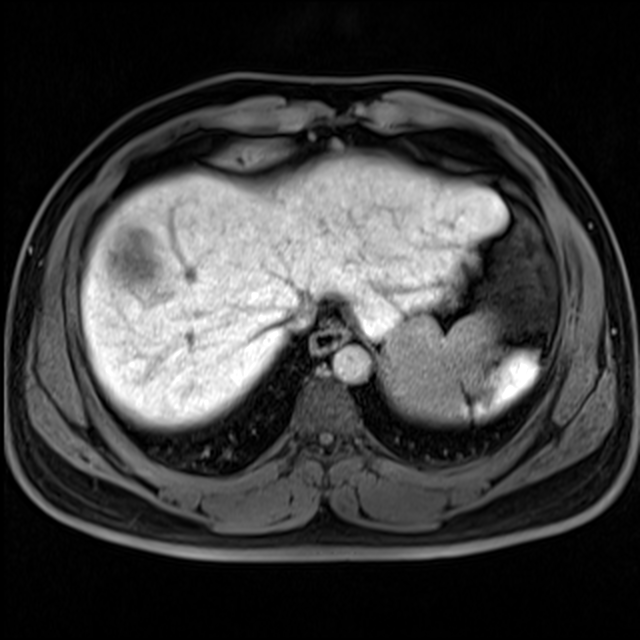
Hepatobiliary-phase MRI of the liver with Gd-EOB-DTPA, axial slice.
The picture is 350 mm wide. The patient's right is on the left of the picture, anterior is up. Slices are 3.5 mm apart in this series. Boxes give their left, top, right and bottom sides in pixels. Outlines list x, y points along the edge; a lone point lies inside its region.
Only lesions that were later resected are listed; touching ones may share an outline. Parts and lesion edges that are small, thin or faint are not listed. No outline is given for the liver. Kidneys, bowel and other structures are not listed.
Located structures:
- Spleen: left=384, top=316, right=495, bottom=419